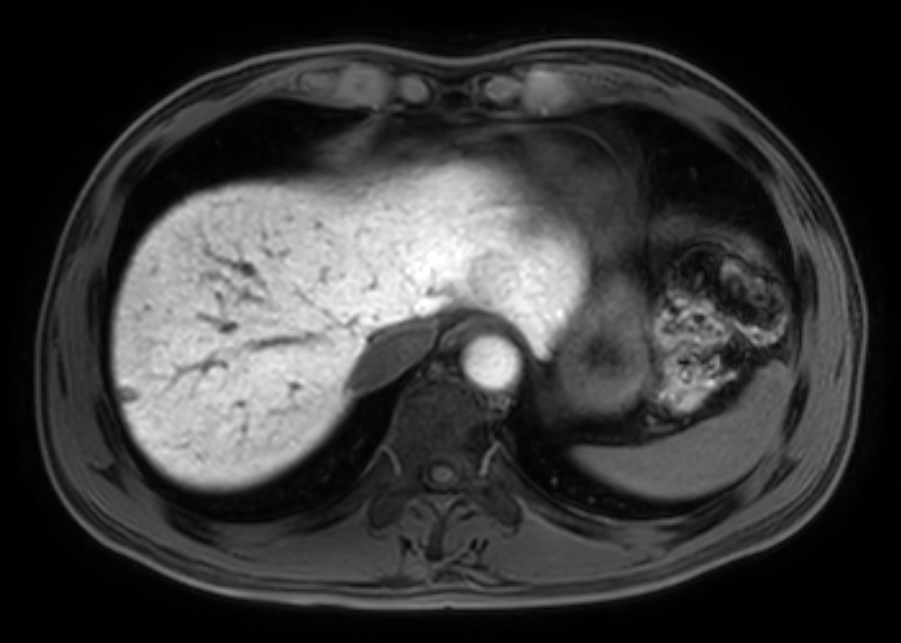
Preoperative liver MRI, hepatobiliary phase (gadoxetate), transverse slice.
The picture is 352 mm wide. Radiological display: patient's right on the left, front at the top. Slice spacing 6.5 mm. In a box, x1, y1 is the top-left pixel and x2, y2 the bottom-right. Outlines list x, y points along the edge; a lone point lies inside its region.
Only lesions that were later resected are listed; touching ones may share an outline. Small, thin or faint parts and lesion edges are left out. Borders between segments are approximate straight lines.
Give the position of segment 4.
Outline 291,182 309,186 371,326 366,337 136,252 160,220 195,195 244,183.
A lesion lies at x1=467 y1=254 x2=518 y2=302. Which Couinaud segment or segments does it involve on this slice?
Segment 2.
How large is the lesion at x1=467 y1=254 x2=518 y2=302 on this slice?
About 20 mm.
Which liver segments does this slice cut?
Segments 2, 4, 7 and 8.
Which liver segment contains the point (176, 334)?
Segment 8.
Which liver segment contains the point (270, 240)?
Segment 4.
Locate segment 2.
Outline 446,166 476,167 500,175 532,233 564,239 575,247 582,270 580,291 542,348 500,312 464,302 373,330 308,181 356,184.